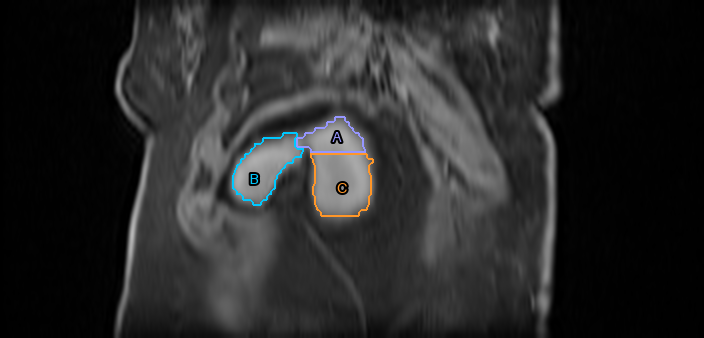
Preoperative liver MRI, hepatobiliary phase (gadoxetate), coronal reformat, with regions outlined and lettered.
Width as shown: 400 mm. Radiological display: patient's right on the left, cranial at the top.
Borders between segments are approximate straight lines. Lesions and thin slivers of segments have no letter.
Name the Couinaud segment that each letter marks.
A: segment II (left lateral section, superior)
B: segment IV (left medial section)
C: segment III (left lateral section, inferior)